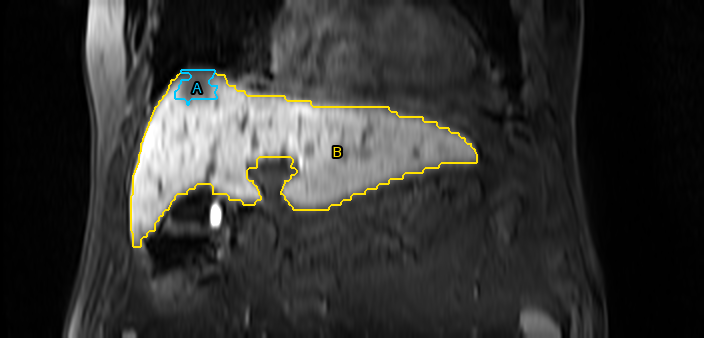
Hepatobiliary-phase MRI of the liver with Gd-EOB-DTPA, coronal reconstruction from the axial series, with lettered outlines.
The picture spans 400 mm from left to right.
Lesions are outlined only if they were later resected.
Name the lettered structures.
A: liver lesion (later resected)
B: liver